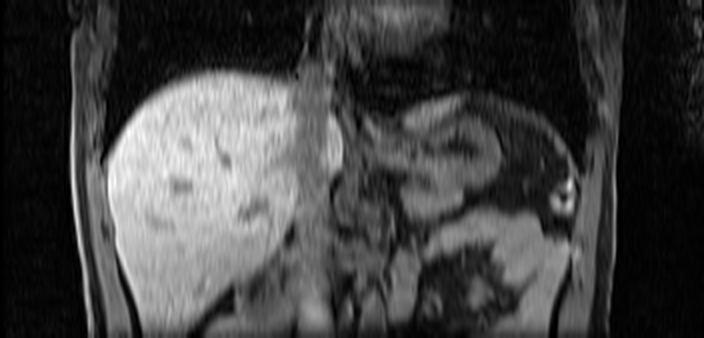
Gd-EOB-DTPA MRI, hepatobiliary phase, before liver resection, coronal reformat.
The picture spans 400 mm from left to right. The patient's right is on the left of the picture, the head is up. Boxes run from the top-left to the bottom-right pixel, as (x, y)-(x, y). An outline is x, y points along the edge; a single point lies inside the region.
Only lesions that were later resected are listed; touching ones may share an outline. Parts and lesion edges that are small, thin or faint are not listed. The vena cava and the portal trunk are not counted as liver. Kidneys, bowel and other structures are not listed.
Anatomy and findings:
- Liver: outline (189, 74) (270, 74) (278, 79) (297, 117) (293, 149) (297, 172) (289, 180) (289, 215) (271, 252) (225, 284) (209, 302) (205, 315) (185, 328) (185, 337) (142, 337) (140, 312) (116, 246) (108, 170) (116, 143) (140, 107) (166, 90) (173, 79) (186, 79) and outline (327, 116) (335, 117) (343, 138) (343, 157) (340, 168) (322, 167) (322, 138) (324, 135) (324, 122) and outline (429, 100) (454, 100) (455, 104) (446, 115) (441, 115) (439, 120) (429, 120) (426, 126) (407, 126) (406, 117) (410, 112) (426, 106)
No lesion that was later resected is cut by this slice.